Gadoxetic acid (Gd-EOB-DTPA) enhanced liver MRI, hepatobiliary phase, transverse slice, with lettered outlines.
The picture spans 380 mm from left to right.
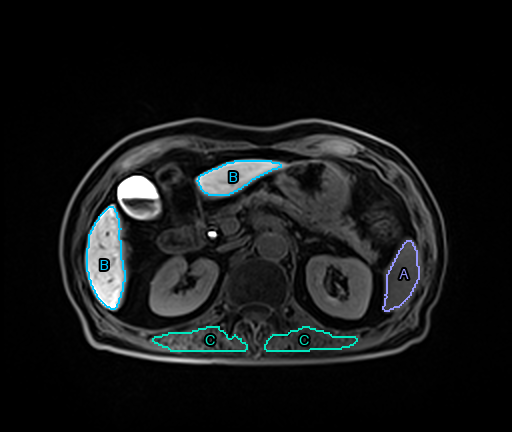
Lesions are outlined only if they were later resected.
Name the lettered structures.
A: spleen
B: liver
C: paraspinal muscle group